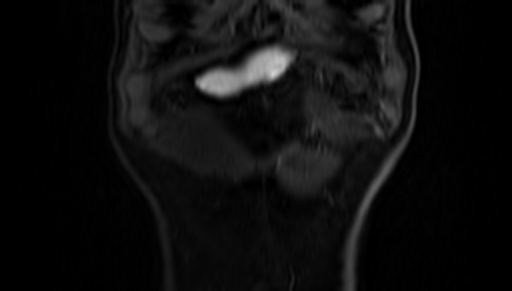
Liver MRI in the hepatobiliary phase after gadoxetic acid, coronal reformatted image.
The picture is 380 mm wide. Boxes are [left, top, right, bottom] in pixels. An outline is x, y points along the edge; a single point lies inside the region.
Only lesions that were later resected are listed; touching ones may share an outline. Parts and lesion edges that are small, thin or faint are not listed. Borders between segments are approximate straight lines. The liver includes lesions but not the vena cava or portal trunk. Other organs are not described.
{"liver": "outline 264,49 281,49 287,57 281,71 270,76 268,80 247,84 228,96 207,92 198,83 200,77 204,77 206,73 216,73 218,69 223,73 234,73 236,69 242,69 246,61 250,61 256,53 262,53"}
This slice passes through no resected lesion.